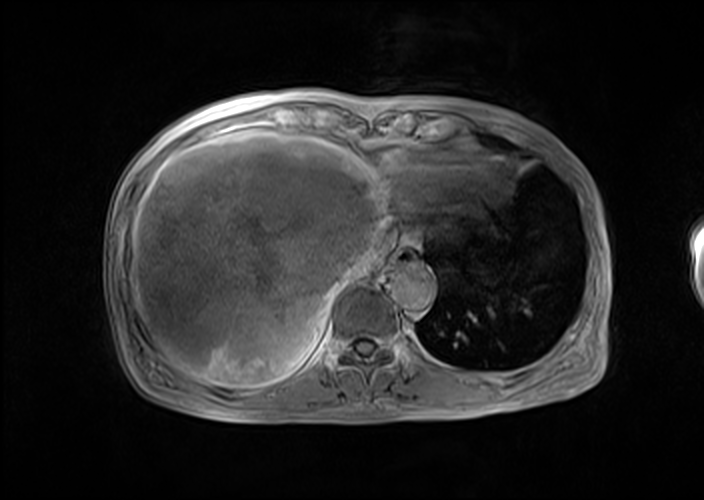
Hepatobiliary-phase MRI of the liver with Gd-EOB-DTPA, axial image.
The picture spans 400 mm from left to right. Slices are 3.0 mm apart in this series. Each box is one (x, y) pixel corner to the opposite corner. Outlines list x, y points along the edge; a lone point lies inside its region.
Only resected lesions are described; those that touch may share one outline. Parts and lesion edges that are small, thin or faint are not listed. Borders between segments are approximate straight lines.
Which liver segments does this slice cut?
Couinaud segments IV, VII and VIII.
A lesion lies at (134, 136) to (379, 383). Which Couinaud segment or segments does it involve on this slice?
Couinaud segment VIII with extension into Couinaud segments VII and IV.
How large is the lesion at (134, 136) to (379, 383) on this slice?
About 153 mm.
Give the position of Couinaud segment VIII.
Outline 242,128 251,128 353,239 373,256 369,265 345,281 326,281 142,311 132,287 132,228 138,204 150,180 170,156 212,136.
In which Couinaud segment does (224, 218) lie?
Couinaud segment VIII.
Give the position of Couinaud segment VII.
Outline 326,282 343,282 343,287 333,294 317,339 287,373 263,385 230,385 194,373 158,343 144,317 144,312 150,310.